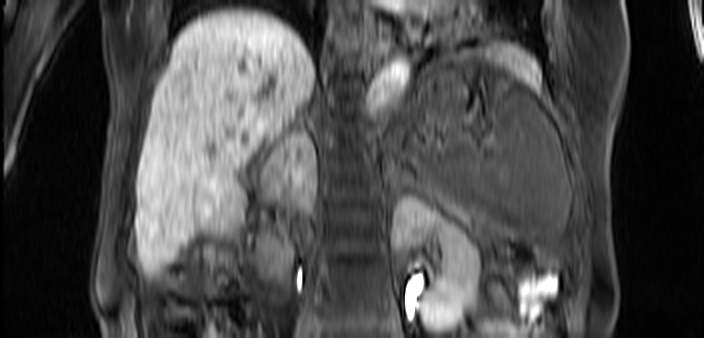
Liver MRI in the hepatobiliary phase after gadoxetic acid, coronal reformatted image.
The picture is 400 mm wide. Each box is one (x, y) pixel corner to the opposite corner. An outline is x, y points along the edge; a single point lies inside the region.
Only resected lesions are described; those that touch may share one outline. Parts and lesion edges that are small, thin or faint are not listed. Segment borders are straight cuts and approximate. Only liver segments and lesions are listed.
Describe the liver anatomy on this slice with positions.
S2: (522, 63). S6 lies at (186, 179). S7 lies at (234, 68).